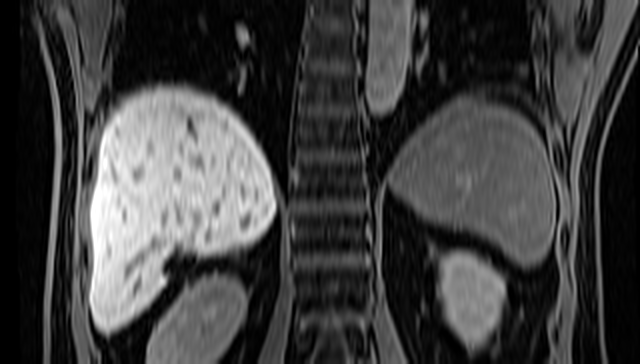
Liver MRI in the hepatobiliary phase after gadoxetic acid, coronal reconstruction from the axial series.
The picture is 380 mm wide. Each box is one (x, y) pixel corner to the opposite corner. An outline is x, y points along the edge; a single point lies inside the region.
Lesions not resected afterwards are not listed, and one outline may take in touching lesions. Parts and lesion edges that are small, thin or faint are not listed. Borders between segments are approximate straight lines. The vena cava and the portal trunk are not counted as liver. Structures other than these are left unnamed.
Liver: (90, 86) to (275, 333). The spleen lies at (388, 96) to (555, 267).
This slice passes through no resected lesion.